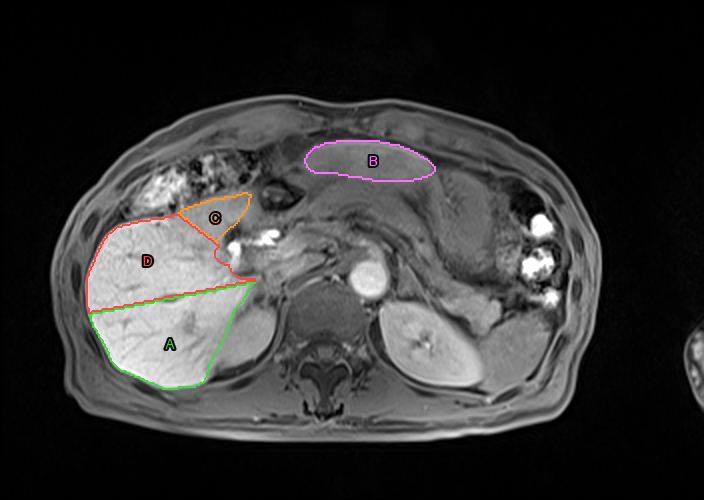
Hepatobiliary-phase MRI of the liver with Gd-EOB-DTPA, axial slice, with lettered outlines.
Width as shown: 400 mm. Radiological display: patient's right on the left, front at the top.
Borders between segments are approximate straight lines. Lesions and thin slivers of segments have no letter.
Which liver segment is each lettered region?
A: segment 6
B: segment 3
C: segment 4
D: segment 5